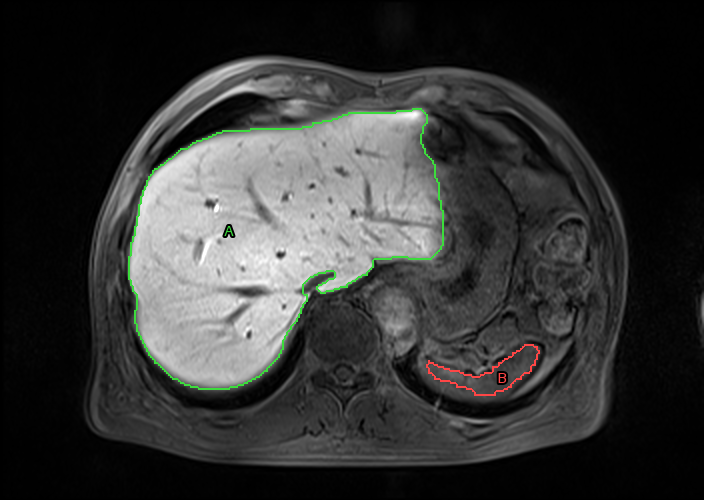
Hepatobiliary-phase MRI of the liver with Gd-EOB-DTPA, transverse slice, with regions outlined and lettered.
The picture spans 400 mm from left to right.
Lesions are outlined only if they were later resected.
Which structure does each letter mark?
A: liver
B: spleen